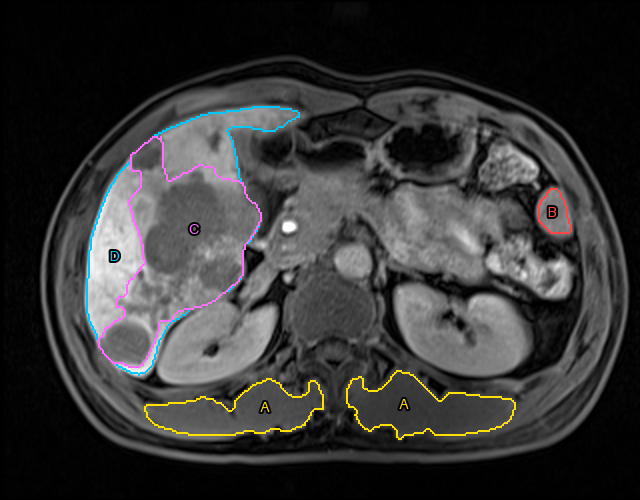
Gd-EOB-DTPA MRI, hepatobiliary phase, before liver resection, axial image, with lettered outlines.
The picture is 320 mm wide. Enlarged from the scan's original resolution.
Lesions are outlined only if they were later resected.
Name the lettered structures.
A: paraspinal muscle group
B: spleen
C: focal liver lesion (later resected)
D: liver